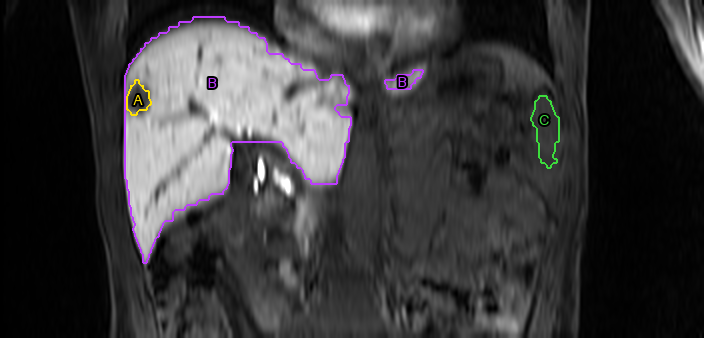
Hepatobiliary-phase MRI of the liver with Gd-EOB-DTPA, coronal reformat, with regions outlined and lettered.
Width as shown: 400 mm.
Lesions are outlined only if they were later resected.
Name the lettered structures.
A: focal liver lesion (later resected)
B: liver
C: spleen